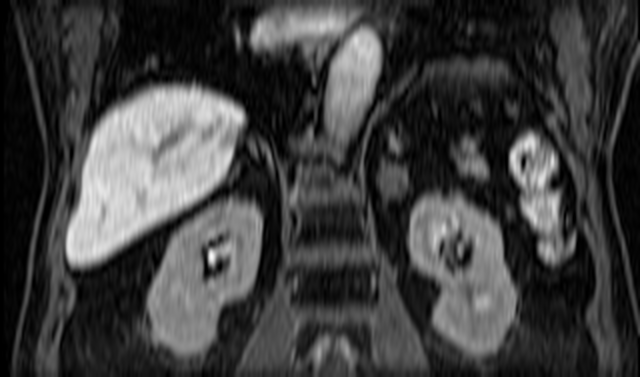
Hepatobiliary-phase MRI of the liver with Gd-EOB-DTPA, coronal reconstruction from the axial series.
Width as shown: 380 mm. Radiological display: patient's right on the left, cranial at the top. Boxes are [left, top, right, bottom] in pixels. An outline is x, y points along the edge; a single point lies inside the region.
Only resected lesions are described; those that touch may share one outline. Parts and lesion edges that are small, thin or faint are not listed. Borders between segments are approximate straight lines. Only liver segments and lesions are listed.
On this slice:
- Segment V: outline 87,153 146,153 143,163 151,177 180,177 183,183 202,183 204,188 212,188 213,193 199,193 196,199 139,199 136,205 80,205 80,184
- Segment VI: outline 199,194 205,198 198,205 183,211 180,217 171,217 168,223 159,223 156,229 147,229 106,264 95,264 92,270 71,270 66,263 68,225 77,206 136,206 139,200 196,200 and outline 149,153 232,153 233,163 225,181 217,184 214,193 212,187 204,187 202,182 183,182 180,176 151,176 144,163
- Segment VII: outline 145,88 204,88 240,106 245,128 234,153 126,152 127,147 146,147 148,136 159,130 172,130 182,110 164,99 138,99
- Segment VIII: outline 134,95 137,100 164,100 167,106 180,106 179,116 173,119 173,128 149,134 146,146 127,146 125,152 90,152 88,142 100,119 106,116 111,106 124,106
No lesion that was later resected is cut by this slice.